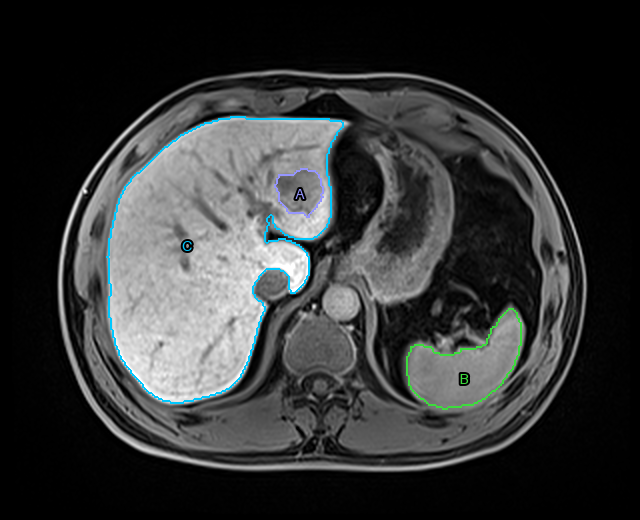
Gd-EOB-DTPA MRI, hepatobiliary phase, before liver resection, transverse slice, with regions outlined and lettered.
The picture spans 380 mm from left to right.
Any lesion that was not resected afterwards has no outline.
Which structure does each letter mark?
A: hepatic lesion (later resected)
B: spleen
C: liver